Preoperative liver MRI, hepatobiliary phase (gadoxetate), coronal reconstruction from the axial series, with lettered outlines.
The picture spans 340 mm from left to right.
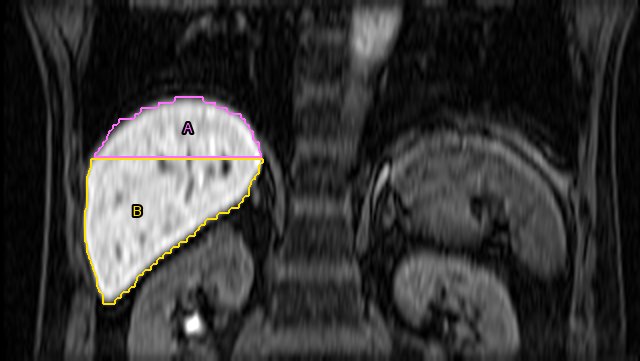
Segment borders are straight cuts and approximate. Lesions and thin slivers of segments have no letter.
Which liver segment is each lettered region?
A: segment 7
B: segment 6